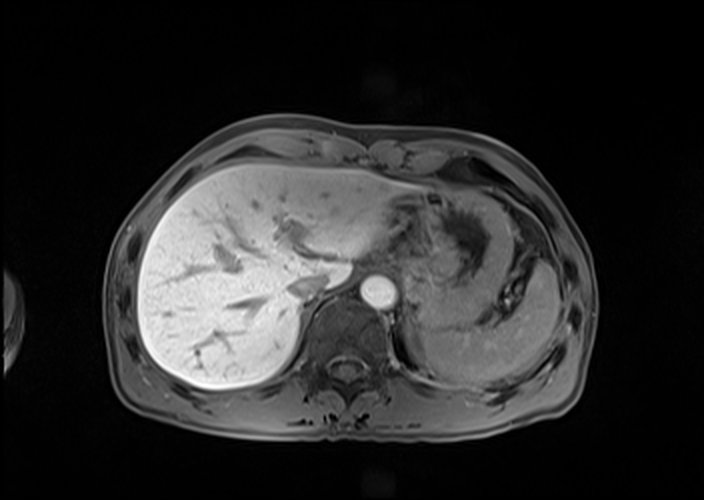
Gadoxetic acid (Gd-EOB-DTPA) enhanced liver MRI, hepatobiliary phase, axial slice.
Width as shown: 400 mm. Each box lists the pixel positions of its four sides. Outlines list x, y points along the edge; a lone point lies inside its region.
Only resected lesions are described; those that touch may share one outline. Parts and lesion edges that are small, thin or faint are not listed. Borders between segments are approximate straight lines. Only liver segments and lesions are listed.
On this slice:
- Segment I: left=296, top=258, right=351, bottom=287
- Segment II: left=304, top=170, right=411, bottom=257
- Segment IV: outline (246, 162) (309, 168) (303, 194) (303, 223) (295, 219) (286, 221) (279, 236) (299, 256) (295, 262) (297, 275) (178, 199) (204, 176)
- Segment VII: outline (286, 290) (293, 290) (293, 295) (299, 298) (293, 347) (277, 371) (255, 383) (231, 389) (202, 389) (162, 367) (144, 345) (154, 338)
- Segment VIII: outline (176, 200) (293, 272) (299, 278) (295, 287) (142, 341) (138, 327) (140, 264) (156, 226)
No resected lesion lies on this slice.